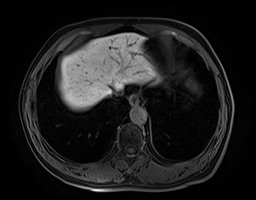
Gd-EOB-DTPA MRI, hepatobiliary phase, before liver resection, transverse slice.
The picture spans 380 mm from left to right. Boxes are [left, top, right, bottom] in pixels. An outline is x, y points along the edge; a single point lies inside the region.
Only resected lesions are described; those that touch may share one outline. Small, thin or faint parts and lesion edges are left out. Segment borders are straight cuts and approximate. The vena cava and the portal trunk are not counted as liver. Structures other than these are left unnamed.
{"liver": "[60, 33, 161, 109]"}
No lesion that was later resected is cut by this slice.